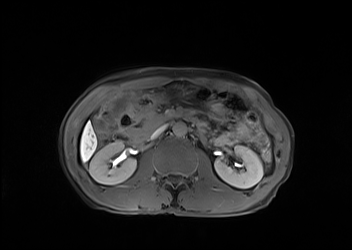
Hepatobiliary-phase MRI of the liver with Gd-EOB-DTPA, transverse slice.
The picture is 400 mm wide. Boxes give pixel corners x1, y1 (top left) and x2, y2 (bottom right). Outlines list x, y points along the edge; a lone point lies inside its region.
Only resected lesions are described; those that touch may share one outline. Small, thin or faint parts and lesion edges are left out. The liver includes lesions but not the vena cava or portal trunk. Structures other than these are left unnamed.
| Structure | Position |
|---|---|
| liver | x1=81 y1=120 x2=96 y2=162 |
| right paraspinal muscle group | (149, 196) |
| left paraspinal muscle group | x1=178 y1=185 x2=248 y2=210 |
This slice passes through no resected lesion.